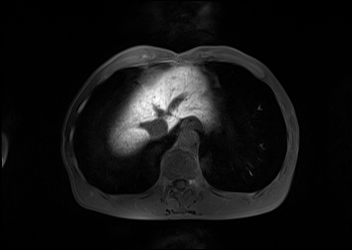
Gd-EOB-DTPA MRI, hepatobiliary phase, before liver resection: 8 axial slices through the liver, ordered from head to feet.
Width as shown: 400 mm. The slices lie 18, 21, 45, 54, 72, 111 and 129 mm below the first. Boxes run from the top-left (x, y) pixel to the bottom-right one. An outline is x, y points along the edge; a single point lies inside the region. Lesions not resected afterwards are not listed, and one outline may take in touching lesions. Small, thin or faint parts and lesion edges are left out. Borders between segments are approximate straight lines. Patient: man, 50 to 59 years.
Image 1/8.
Cuts segments I, II, IV, VII and VIII.
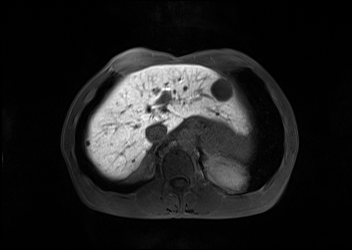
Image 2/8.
Cuts segments I, II, IV, VII and VIII. Lesion at (210, 78) to (232, 102), located in segment II, measuring 29 mm on this slice, darker than the surrounding parenchyma.
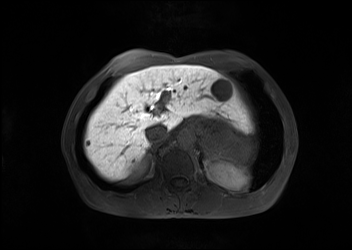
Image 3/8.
Cuts segments I, II, IV, VII and VIII. Lesion at (210, 78) to (232, 101), in segment II, longest diameter 29 mm here, hypointense to the surrounding liver.
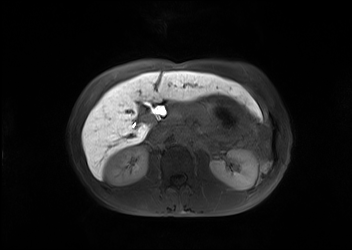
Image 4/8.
Cuts segments III, IV, V and VI.
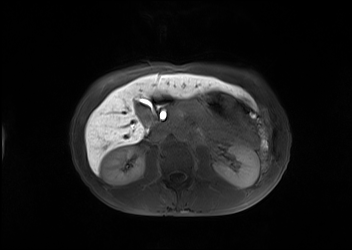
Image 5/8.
Cuts segments III, IV, V and VI.
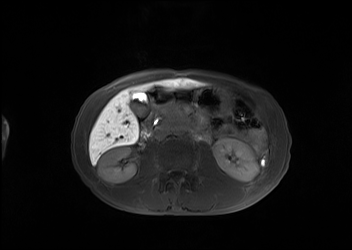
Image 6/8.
Cuts segments III, IV, V and VI.
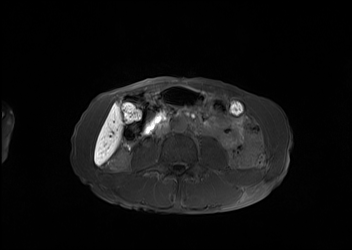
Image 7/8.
Cuts the liver.
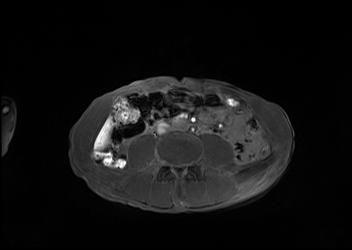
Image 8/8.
Cuts segment VI.
Overall: lesion in segment II, extending into segment III, up to 29 mm across; later resected. Pathology after resection: hepatocellular carcinoma. Pathology of the surrounding liver: fibrosis or cirrhosis.